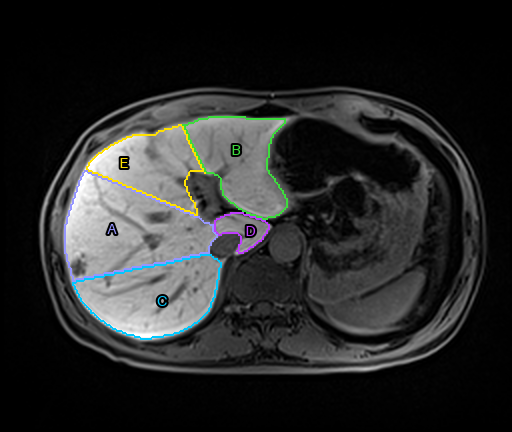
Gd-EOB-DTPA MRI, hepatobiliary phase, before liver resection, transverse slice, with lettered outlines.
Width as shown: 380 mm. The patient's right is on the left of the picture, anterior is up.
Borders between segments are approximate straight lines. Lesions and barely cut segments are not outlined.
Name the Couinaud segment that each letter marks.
A: segment VIII
B: segment III
C: segment VII
D: segment I
E: segment IV